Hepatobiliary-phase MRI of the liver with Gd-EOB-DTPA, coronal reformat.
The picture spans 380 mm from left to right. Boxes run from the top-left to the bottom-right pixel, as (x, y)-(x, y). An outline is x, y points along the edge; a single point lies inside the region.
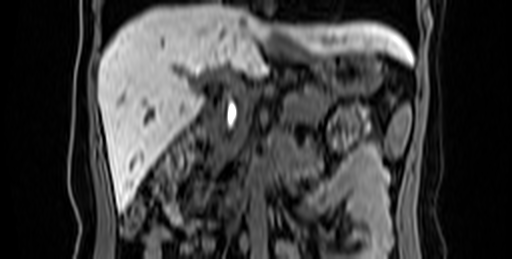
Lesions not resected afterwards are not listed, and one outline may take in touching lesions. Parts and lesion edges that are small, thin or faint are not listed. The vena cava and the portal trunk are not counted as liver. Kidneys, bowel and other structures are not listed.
Located structures:
- Liver: outline (157, 4) (220, 4) (223, 8) (238, 8) (260, 24) (268, 24) (271, 31) (267, 47) (261, 49) (267, 71) (264, 76) (245, 76) (224, 60) (206, 72) (185, 72) (183, 75) (189, 87) (203, 94) (203, 104) (193, 120) (189, 120) (157, 154) (139, 179) (133, 197) (120, 209) (98, 99) (100, 61) (122, 25) and box (278, 20)-(411, 60)
- Spleen: outline (405, 105) (407, 106) (407, 120) (411, 124) (405, 126) (405, 140) (397, 157) (394, 150) (388, 148) (388, 130) (398, 110) (403, 109)